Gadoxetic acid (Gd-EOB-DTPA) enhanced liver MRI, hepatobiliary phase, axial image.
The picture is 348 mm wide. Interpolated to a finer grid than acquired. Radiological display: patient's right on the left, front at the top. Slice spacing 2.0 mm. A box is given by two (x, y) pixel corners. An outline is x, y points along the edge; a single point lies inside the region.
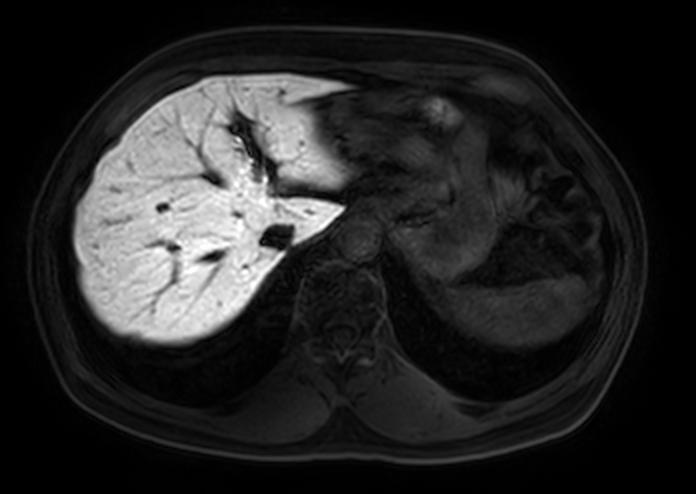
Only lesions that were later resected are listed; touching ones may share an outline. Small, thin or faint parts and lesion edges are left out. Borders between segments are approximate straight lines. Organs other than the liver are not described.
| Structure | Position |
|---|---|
| segment 1 | outline (274, 198) (313, 198) (341, 204) (343, 209) (325, 229) (292, 245) (290, 234) (294, 224) (272, 225) (270, 221) (270, 204) |
| segment 3 | outline (232, 76) (315, 76) (347, 82) (357, 88) (289, 106) (307, 108) (313, 116) (315, 141) (343, 166) (345, 179) (339, 189) (314, 189) (282, 179) (276, 173) (274, 160) (254, 147) (254, 126) (242, 119) |
| segment 4 | outline (216, 76) (231, 76) (233, 80) (241, 117) (232, 113) (225, 131) (241, 138) (245, 151) (253, 158) (255, 171) (267, 178) (269, 189) (265, 197) (273, 198) (269, 207) (164, 99) (183, 92) (194, 82) |
| segment 7 | outline (256, 244) (260, 248) (279, 248) (285, 257) (259, 280) (255, 297) (233, 319) (193, 337) (150, 341) (118, 333) (90, 309) (84, 295) |
| segment 8 | outline (162, 100) (269, 208) (271, 225) (263, 230) (255, 245) (84, 293) (78, 281) (82, 262) (76, 251) (80, 202) (92, 189) (100, 158) (119, 148) (134, 122) |